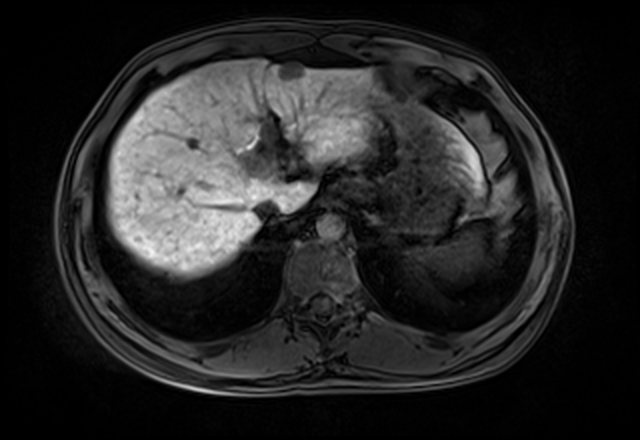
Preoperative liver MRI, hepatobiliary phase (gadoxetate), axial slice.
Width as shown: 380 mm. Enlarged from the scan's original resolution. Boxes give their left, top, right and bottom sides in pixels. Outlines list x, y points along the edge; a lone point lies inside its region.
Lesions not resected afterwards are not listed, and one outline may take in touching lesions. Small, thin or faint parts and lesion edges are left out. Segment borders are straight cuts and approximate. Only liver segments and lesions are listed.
Segment 1 is seen at left=262, top=180, right=315, bottom=213. Segment 3: left=266, top=62, right=385, bottom=163. Segment 4 lies at outline (250, 58) (267, 62) (265, 113) (259, 118) (257, 141) (249, 149) (238, 151) (180, 78) (214, 62). Segment 7: outline (110, 186) (175, 196) (198, 204) (253, 206) (259, 227) (223, 263) (199, 275) (178, 275) (144, 261) (122, 243) (110, 221). Segment 8: outline (178, 78) (237, 150) (237, 161) (245, 173) (263, 182) (263, 201) (255, 205) (216, 205) (110, 185) (110, 160) (120, 132) (150, 94). The hepatic lesion is seen at left=278, top=62, right=305, bottom=81, lying in segment 3, measuring 17 mm on this slice, hypointense relative to the liver.